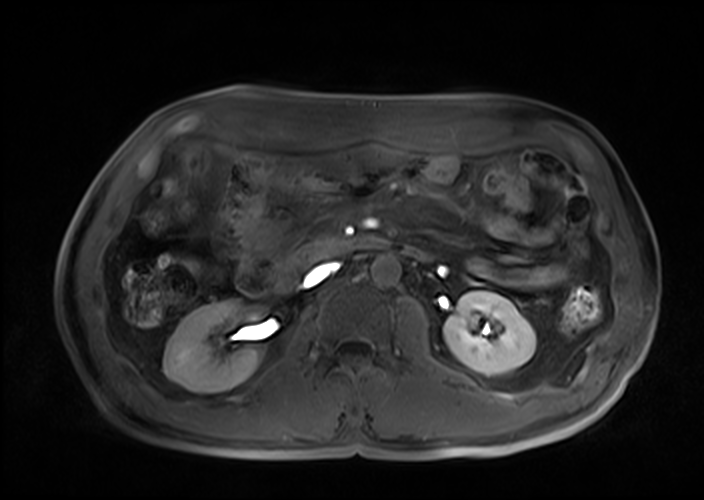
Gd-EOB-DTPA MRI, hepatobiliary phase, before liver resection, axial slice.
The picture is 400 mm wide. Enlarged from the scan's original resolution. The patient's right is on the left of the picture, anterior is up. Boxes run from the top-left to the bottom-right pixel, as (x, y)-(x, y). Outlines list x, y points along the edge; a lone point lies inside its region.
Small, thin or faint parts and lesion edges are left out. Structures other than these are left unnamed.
Anatomy and findings:
- Right paraspinal muscle group (erector spinae): (294, 406)
- Left paraspinal muscle group (erector spinae): outline (404, 376) (427, 378) (468, 392) (497, 396) (515, 404) (519, 415) (505, 425) (451, 435) (378, 435) (362, 405) (362, 386) (380, 378) (399, 380)